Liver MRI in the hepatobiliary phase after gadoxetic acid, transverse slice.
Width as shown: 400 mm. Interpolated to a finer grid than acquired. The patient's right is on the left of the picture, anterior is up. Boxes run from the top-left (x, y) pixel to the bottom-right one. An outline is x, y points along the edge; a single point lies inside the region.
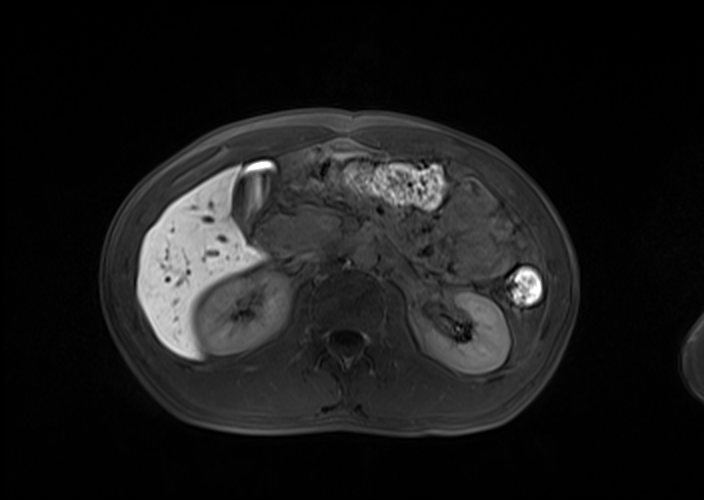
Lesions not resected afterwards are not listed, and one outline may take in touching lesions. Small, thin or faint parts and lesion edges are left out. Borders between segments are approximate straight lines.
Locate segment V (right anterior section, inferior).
Outline 172,204 203,216 212,224 241,232 245,245 265,254 267,259 241,271 138,281 140,246 148,230.
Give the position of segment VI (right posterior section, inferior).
Outline 222,272 239,273 218,281 202,293 191,314 203,359 190,361 166,349 144,317 136,295 136,282.
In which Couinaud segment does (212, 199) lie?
Segment IV (left medial section).
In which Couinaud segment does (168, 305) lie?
Segment VI (right posterior section, inferior).
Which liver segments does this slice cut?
Segments IV, V and VI.
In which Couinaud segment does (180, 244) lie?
Segment V (right anterior section, inferior).